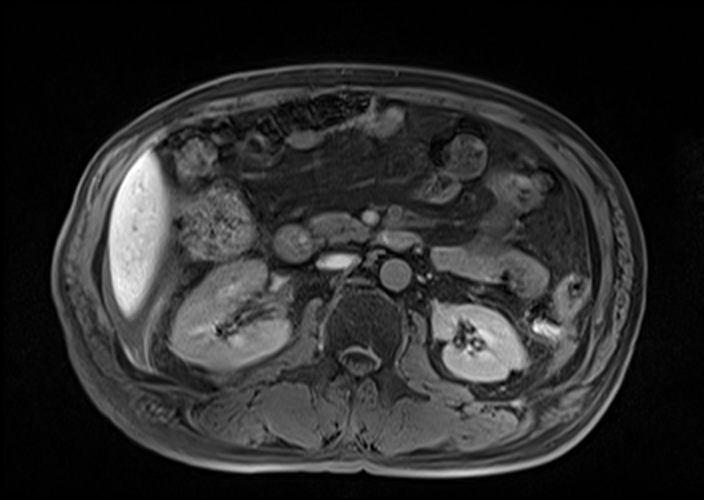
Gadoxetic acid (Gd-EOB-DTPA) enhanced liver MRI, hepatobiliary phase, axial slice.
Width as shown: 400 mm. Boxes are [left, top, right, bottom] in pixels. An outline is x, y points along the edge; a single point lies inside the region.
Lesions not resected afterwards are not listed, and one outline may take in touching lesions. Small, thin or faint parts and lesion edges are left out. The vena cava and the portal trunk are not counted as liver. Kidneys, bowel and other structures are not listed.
The liver lies at [110, 154, 165, 313]. The right paraspinal muscle group (erector spinae) occupies [192, 382, 343, 447]. The left paraspinal muscle group (erector spinae) is seen at [356, 398, 515, 455].
This slice passes through no resected lesion.